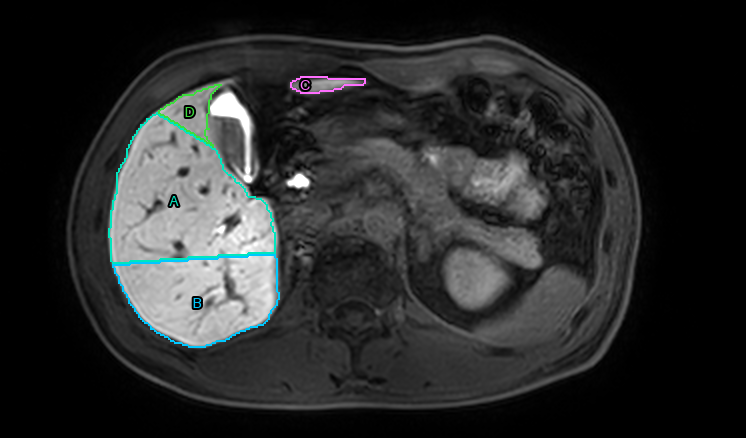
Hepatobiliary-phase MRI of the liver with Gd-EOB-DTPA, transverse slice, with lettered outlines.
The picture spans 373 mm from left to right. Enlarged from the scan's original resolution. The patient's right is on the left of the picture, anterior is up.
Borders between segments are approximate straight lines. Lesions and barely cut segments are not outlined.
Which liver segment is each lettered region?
A: Couinaud segment V
B: Couinaud segment VI
C: Couinaud segment III
D: Couinaud segment IV